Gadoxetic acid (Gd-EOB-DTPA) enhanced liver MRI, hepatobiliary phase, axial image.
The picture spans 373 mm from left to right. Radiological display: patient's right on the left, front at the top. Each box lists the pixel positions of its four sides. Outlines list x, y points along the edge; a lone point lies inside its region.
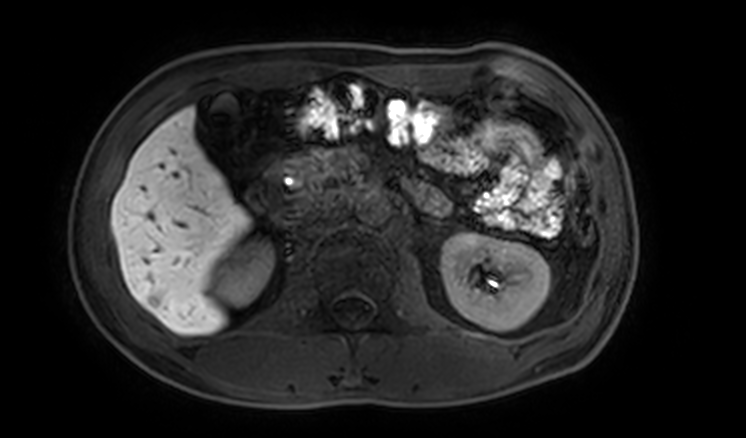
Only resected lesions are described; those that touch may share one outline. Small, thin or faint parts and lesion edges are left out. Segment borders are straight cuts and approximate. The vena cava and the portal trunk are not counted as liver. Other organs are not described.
{"liver": "outline (186, 104) (197, 106) (197, 149) (219, 170) (233, 201) (249, 218) (247, 235) (215, 258) (207, 276) (205, 295) (227, 310) (229, 321) (221, 331) (197, 337) (182, 337) (146, 309) (128, 285) (114, 241) (116, 198) (124, 187) (132, 158) (160, 122)", "right paraspinal musculature": "outline (314, 334) (343, 336) (351, 350) (351, 361) (345, 371) (329, 378) (333, 386) (329, 391) (238, 391) (210, 381) (196, 365) (196, 356) (220, 340) (279, 340)", "left paraspinal musculature": "outline (420, 328) (439, 328) (440, 332) (455, 332) (468, 340) (497, 346) (509, 354) (513, 367) (501, 381) (449, 395) (404, 395) (380, 389) (378, 376) (366, 373) (360, 365) (360, 338) (405, 336)"}